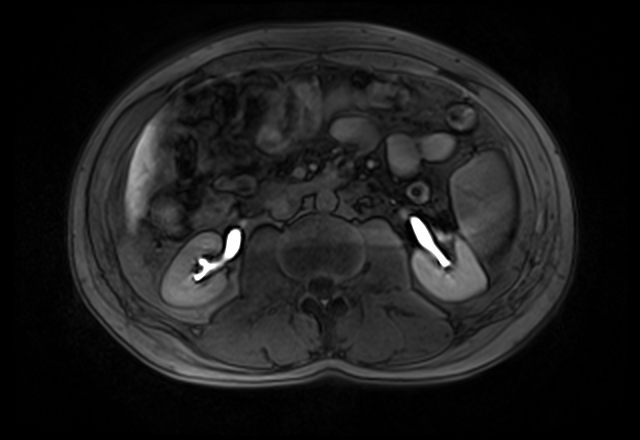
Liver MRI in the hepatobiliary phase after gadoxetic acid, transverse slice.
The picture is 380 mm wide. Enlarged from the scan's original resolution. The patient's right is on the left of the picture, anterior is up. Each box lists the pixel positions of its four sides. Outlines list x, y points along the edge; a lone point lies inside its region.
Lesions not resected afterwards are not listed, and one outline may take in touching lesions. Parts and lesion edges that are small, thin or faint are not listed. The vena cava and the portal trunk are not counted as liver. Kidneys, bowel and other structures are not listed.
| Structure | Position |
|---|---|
| liver | outline (146, 128) (151, 128) (151, 137) (149, 138) (149, 159) (151, 160) (151, 167) (149, 168) (147, 177) (141, 184) (141, 201) (139, 202) (139, 211) (132, 217) (128, 211) (128, 200) (126, 199) (126, 194) (128, 193) (128, 182) (130, 181) (130, 166) (132, 165) (132, 160) (136, 155) (138, 144) (140, 143) |
| spleen | left=452, top=152, right=513, bottom=253 |
| right back muscle group (paraspinal) | left=198, top=312, right=321, bottom=369 |
| left back muscle group (paraspinal) | left=336, top=308, right=453, bottom=361 |
No lesion that was later resected is cut by this slice.